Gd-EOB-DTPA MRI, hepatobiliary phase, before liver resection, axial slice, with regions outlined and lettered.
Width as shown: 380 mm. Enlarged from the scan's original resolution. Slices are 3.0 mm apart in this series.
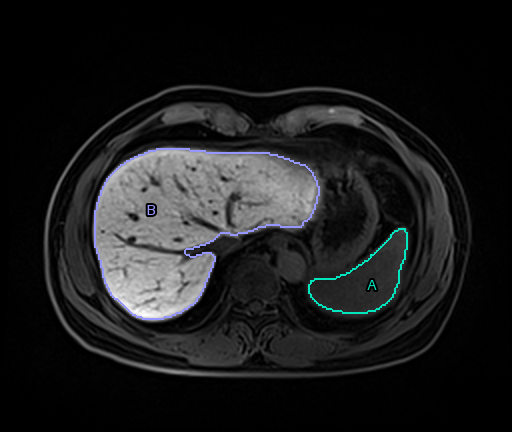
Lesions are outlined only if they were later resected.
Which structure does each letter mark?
A: spleen
B: liver